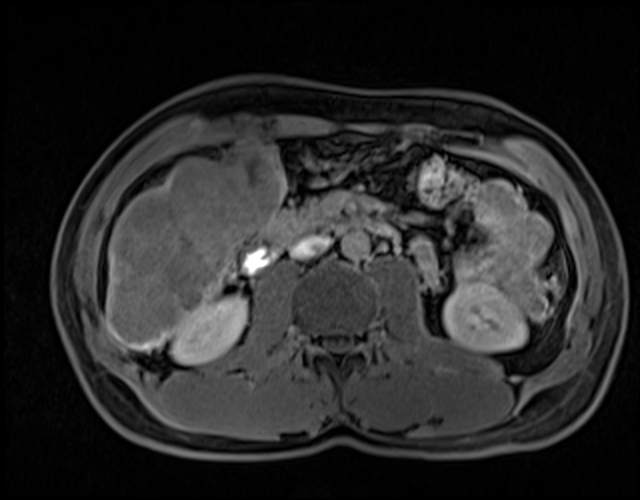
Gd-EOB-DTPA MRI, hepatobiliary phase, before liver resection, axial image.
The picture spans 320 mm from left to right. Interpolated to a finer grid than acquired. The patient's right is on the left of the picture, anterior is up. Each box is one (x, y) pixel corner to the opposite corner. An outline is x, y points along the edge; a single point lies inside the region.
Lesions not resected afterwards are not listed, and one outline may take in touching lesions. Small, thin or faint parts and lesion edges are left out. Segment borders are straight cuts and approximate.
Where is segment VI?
Outline 108,286 221,287 183,327 157,347 132,347 116,339 108,329.
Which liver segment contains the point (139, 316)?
Segment VI.
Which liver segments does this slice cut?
Segments V and VI.
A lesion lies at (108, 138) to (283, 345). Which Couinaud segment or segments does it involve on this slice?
Segment V, extending into segment VI.
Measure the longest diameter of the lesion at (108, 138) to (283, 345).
About 124 mm.
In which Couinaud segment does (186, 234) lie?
Segment V.